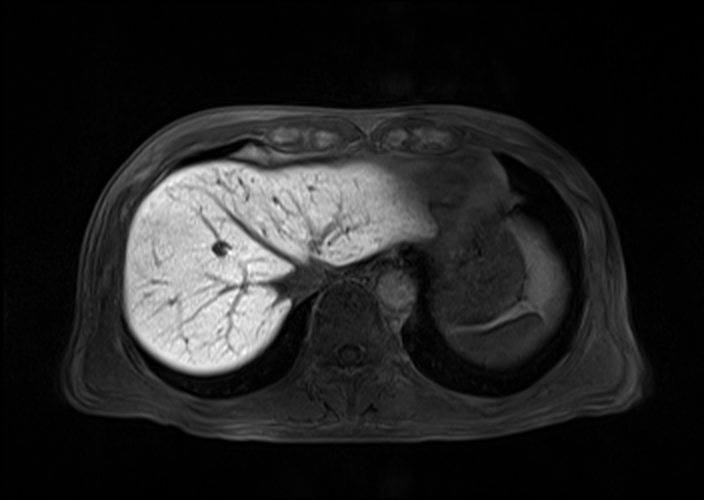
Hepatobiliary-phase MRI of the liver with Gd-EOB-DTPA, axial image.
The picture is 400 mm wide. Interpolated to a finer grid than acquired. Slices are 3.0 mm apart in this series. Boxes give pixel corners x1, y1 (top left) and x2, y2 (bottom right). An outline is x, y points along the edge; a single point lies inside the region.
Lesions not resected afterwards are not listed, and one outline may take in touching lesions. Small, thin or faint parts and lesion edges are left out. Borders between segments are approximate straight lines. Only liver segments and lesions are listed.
Segment II lies at outline 294,164 336,168 348,164 377,164 401,176 415,190 433,220 433,233 423,239 396,241 355,263 326,263 316,249 292,167. Segment IV lies at outline 206,162 229,162 256,168 291,166 319,257 310,255 303,261 290,261 176,173. Segment VII occupies outline 258,284 269,284 280,300 291,300 291,305 265,347 233,369 219,373 202,375 168,365 146,349 132,333 126,319 124,292. Segment VIII: outline 172,172 293,262 291,273 283,279 257,285 124,291 126,244 134,212.
No lesion that was later resected is cut by this slice.